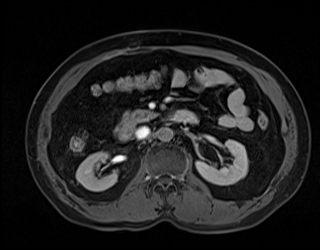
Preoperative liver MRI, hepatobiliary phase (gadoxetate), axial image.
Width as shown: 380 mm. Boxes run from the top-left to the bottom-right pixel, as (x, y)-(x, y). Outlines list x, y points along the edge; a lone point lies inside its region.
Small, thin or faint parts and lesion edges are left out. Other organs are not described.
The right back muscle group (paraspinal) occupies outline (139, 187) (146, 195) (155, 193) (163, 200) (163, 207) (154, 209) (158, 212) (156, 216) (107, 221) (89, 213) (89, 206) (115, 203) (124, 199). The left back muscle group (paraspinal) is seen at outline (184, 190) (195, 191) (220, 206) (236, 205) (239, 209) (242, 209) (242, 212) (233, 219) (220, 224) (179, 220) (173, 212) (175, 207) (168, 201) (168, 197) (173, 193) (181, 196).